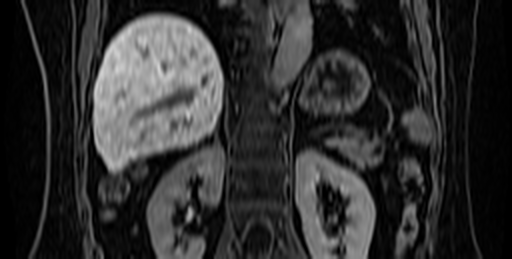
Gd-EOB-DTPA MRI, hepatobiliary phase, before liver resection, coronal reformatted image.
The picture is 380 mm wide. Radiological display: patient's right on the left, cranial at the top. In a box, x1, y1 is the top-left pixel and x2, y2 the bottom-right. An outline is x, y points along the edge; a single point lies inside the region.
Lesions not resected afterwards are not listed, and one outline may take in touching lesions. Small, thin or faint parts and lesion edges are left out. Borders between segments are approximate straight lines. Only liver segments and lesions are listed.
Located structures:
- S5: outline 95,89 167,89 171,102 169,108 173,110 175,120 183,130 181,136 185,138 185,144 170,145 168,149 146,153 144,157 133,157 122,169 109,169 94,140
- S6: outline 168,89 221,89 221,108 215,118 215,124 211,132 206,133 200,141 194,141 192,145 186,144 186,138 182,136 184,130 176,120 174,110 170,108 172,102
- S7: outline 164,16 178,16 180,20 186,20 203,33 217,57 223,78 222,88 172,88 166,79 166,53 162,35
- S8: outline 139,16 163,16 161,35 165,53 165,79 171,88 96,88 108,45 127,24 131,24
No resected lesion lies on this slice.